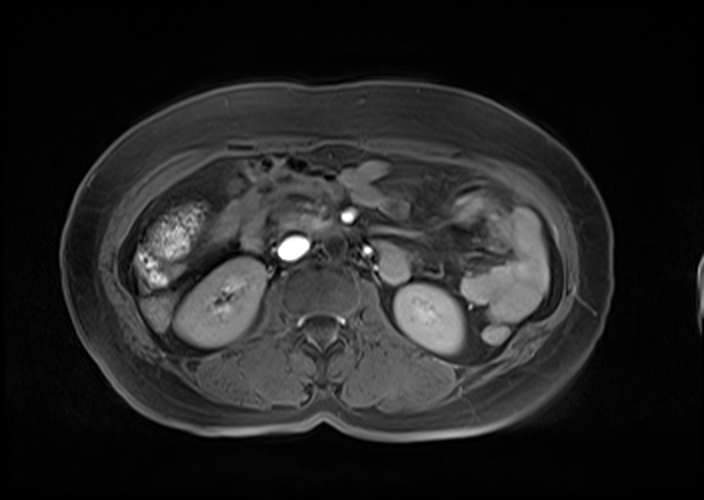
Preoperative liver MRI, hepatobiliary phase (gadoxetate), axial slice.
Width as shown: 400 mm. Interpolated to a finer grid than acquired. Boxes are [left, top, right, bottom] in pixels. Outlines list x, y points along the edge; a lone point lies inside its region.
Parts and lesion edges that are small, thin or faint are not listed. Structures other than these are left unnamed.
The right paraspinal muscle group (erector spinae) is seen at [196, 346, 313, 405]. The left paraspinal muscle group (erector spinae) occupies [332, 346, 455, 409].